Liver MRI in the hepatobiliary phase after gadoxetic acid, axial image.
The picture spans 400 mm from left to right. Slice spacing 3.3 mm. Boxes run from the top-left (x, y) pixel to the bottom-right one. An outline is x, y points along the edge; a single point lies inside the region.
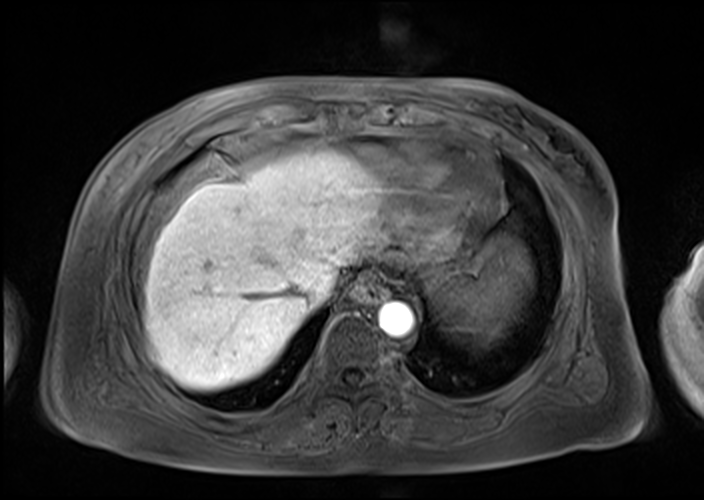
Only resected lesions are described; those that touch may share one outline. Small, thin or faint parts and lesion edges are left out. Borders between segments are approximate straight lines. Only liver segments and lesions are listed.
Located structures:
- Segment I: (306, 270) to (337, 309)
- Segment II: (302, 152) to (421, 287)
- Segment IV: outline 294,154 301,154 301,285 180,211 196,192 212,184 243,184 268,164 281,164
- Segment VII: (146, 296) to (309, 385)
- Segment VIII: outline 176,212 183,212 190,220 217,232 226,242 245,250 258,262 291,278 297,285 289,290 287,297 144,307 148,266 164,226
No resected lesion lies on this slice.